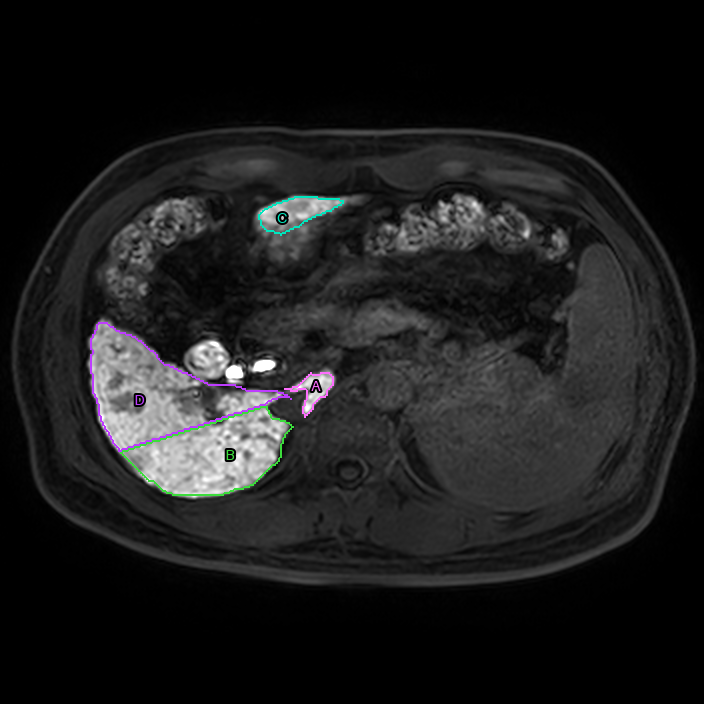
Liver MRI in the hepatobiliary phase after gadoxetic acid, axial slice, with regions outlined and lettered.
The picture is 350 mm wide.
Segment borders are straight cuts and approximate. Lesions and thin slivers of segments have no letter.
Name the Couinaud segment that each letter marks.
A: segment I
B: segment VI
C: segment III
D: segment V